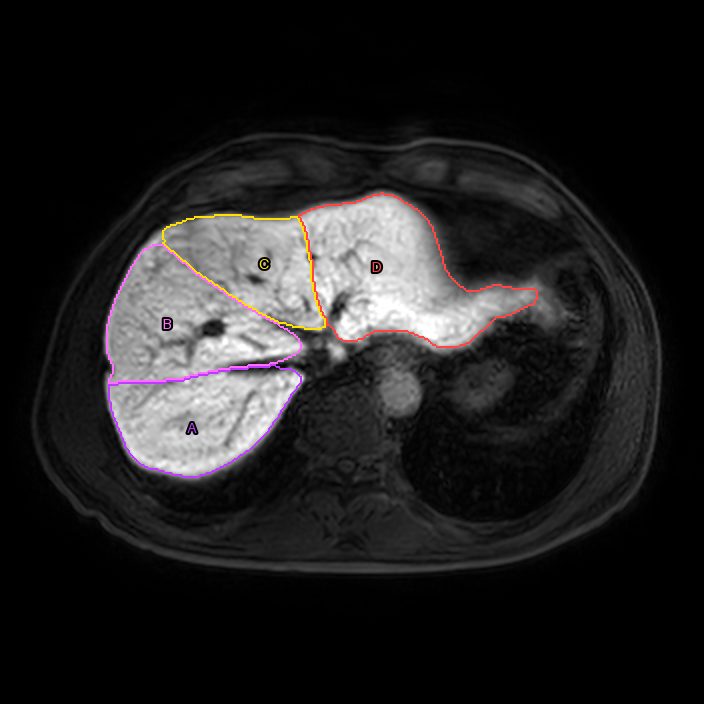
Hepatobiliary-phase MRI of the liver with Gd-EOB-DTPA, axial image, with regions outlined and lettered.
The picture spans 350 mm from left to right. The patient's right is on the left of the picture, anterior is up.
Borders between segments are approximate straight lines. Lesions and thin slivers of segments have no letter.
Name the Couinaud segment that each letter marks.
A: S7
B: S8
C: S4
D: S2